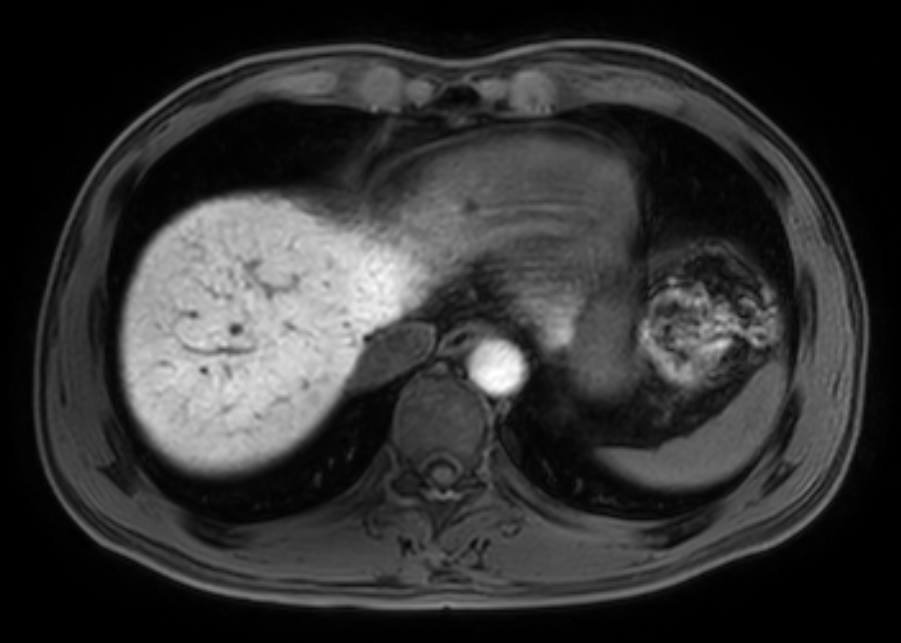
Gadoxetic acid (Gd-EOB-DTPA) enhanced liver MRI, hepatobiliary phase, axial slice.
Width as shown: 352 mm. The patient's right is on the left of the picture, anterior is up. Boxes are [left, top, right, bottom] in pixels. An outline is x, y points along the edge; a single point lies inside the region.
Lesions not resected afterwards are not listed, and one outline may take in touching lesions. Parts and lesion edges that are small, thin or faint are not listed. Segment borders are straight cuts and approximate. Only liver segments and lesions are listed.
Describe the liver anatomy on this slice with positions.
Segment II: outline 322,217 372,239 409,246 423,272 416,299 372,329. Segment IV is seen at outline 250,195 287,199 321,216 371,330 362,336 145,255 166,227 192,209. Segment VII is seen at outline 349,369 330,406 302,437 271,457 239,468 202,470 179,462 155,442 133,405. Segment VIII occupies outline 144,255 361,336 352,368 133,404 122,337 129,290.
No resected lesion lies on this slice.